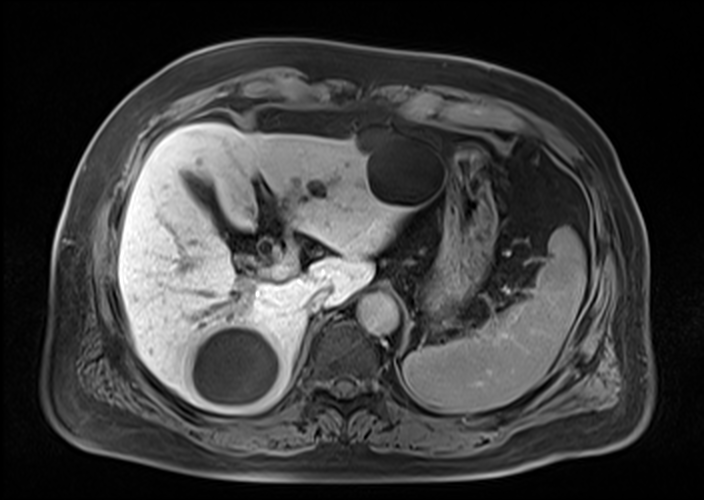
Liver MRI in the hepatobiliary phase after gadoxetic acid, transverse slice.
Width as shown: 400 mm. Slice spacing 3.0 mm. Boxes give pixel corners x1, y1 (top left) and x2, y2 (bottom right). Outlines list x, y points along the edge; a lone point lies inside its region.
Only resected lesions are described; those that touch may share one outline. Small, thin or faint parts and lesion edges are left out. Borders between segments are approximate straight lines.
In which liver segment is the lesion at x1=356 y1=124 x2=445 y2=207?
Couinaud segment II.
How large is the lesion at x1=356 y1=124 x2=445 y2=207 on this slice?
About 58 mm.
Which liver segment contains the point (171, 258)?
Couinaud segment V.
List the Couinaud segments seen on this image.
Couinaud segments I, II, IV, V and VI.
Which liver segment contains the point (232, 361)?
Couinaud segment VI.
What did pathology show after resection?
Hepatic cyst.